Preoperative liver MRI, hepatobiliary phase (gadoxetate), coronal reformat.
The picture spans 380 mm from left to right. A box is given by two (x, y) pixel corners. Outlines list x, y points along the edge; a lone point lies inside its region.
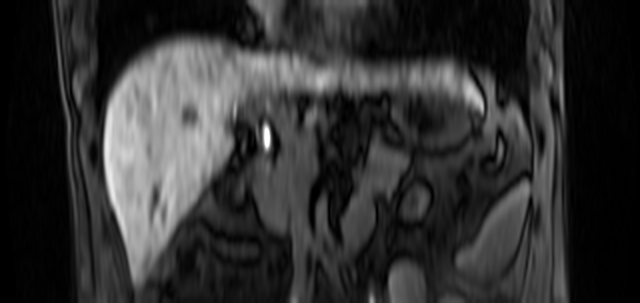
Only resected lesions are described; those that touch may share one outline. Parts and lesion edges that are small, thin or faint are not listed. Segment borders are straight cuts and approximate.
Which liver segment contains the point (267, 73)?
Segment IV (left medial section).
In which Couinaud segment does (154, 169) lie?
Segment V (right anterior section, inferior).
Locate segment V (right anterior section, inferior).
Outline (106, 121) (223, 121) (223, 129) (231, 137) (227, 160) (197, 193) (195, 200) (175, 223) (165, 246) (140, 277) (132, 276) (124, 233) (108, 190) (104, 165).
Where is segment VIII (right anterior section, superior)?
Outline (187, 30) (192, 35) (216, 35) (239, 51) (247, 51) (251, 90) (245, 99) (223, 120) (198, 120) (196, 110) (185, 110) (185, 120) (106, 120) (114, 87) (136, 56) (167, 35) (185, 35).
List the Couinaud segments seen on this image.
Segments II, IV, V and VIII.